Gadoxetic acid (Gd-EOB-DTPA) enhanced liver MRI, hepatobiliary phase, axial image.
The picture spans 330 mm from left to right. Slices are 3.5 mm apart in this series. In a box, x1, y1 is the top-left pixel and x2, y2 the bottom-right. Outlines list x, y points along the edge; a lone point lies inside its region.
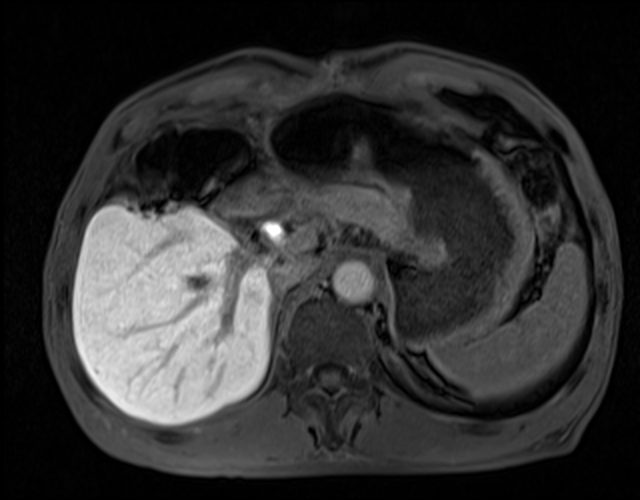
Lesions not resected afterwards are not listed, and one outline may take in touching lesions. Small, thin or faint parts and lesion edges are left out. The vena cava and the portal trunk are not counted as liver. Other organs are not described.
Located structures:
- Liver: x1=74 y1=202 x2=273 y2=425
- Spleen: outline 564,246 577,248 583,258 585,303 581,327 563,357 541,377 501,395 484,395 446,375 432,350 436,346 477,344 478,340 489,338 490,334 505,330 519,320 546,293 556,254